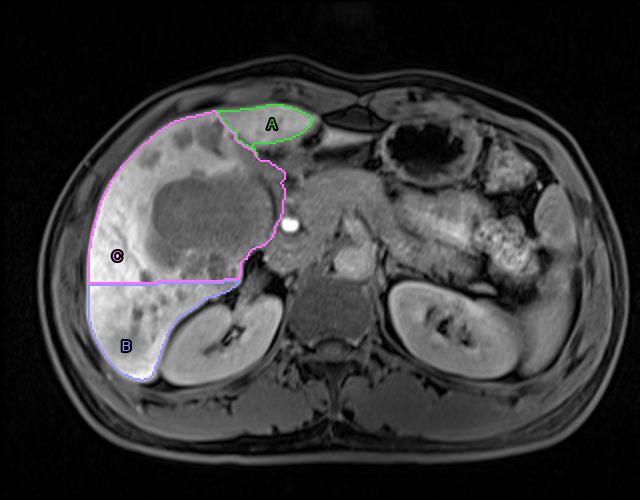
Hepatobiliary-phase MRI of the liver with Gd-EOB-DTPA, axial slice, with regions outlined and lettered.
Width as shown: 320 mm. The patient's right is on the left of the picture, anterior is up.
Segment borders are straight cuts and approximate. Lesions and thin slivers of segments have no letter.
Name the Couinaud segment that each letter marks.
A: Couinaud segment IV
B: Couinaud segment VI
C: Couinaud segment V